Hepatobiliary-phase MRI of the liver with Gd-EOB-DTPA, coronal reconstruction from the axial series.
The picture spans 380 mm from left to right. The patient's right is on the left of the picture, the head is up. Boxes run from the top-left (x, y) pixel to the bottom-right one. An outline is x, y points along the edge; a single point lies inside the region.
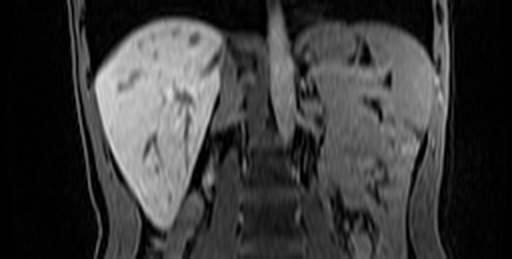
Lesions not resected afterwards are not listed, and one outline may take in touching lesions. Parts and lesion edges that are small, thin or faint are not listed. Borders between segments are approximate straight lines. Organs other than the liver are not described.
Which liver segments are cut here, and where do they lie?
Segment VI lies at (155, 140). Segment VII is seen at (171, 56).
No resected lesion lies on this slice.